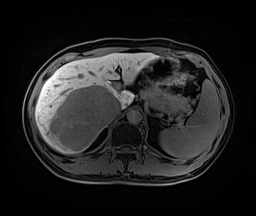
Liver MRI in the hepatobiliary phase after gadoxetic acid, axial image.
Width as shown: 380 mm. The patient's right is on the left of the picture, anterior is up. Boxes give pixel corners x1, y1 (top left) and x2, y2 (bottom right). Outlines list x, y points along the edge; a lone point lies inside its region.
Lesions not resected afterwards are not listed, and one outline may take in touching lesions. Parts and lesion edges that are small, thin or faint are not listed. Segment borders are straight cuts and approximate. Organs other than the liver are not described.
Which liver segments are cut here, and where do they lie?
S1 lies at (125, 97). S3 is seen at (131, 63). S4 is seen at (105, 66). S7 lies at (70, 127). S8 lies at (77, 81). The lesion is seen at x1=50 y1=85 x2=117 y2=151, lying in S7, partly also S8, measuring 109 mm on this slice, hypointense relative to the liver.